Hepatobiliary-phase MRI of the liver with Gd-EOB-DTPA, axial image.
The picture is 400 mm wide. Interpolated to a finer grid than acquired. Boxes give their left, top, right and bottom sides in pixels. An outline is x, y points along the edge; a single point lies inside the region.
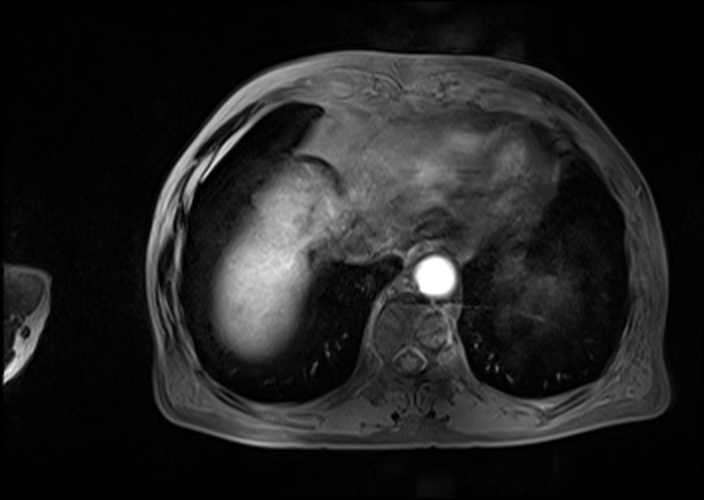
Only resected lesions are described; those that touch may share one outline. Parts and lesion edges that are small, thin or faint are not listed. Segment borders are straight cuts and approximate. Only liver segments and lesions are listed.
Couinaud segment IV is seen at (313, 196). Couinaud segment VII lies at (253, 299). Couinaud segment VIII lies at (279, 228).
This slice passes through no resected lesion.